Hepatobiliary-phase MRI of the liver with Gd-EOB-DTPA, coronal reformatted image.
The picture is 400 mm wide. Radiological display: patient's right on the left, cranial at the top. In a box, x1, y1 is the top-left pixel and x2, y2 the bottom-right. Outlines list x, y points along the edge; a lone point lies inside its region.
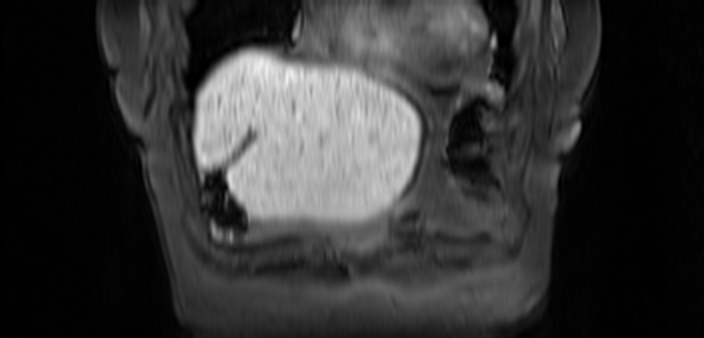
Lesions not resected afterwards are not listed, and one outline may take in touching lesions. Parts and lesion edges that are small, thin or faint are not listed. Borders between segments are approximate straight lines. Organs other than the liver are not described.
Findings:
- Segment II: outline 303,68 360,69 369,79 376,79 379,85 387,85 389,90 400,95 409,110 268,110 275,100 298,83
- Segment III: x1=226 y1=111 x2=419 y2=221
- Segment IV: outline 237,53 270,53 281,63 302,63 301,77 286,94 281,94 267,110 255,117 251,131 245,133 229,157 223,157 220,163 201,163 194,141 198,96 214,70